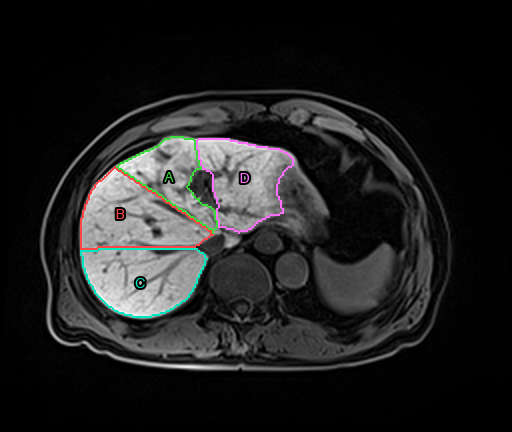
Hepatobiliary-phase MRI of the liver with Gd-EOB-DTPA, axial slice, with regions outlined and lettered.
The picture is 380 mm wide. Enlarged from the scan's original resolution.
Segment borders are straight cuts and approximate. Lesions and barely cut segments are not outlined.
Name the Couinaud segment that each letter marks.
A: Couinaud segment IV
B: Couinaud segment VIII
C: Couinaud segment VII
D: Couinaud segment III